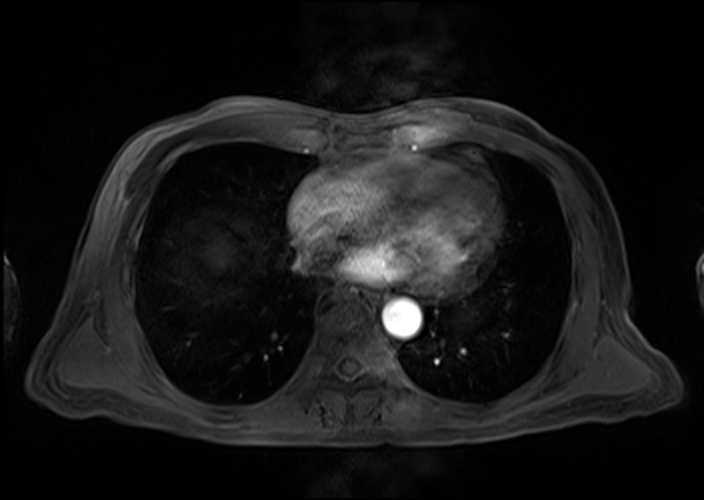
Gadoxetic acid (Gd-EOB-DTPA) enhanced liver MRI, hepatobiliary phase, axial slice.
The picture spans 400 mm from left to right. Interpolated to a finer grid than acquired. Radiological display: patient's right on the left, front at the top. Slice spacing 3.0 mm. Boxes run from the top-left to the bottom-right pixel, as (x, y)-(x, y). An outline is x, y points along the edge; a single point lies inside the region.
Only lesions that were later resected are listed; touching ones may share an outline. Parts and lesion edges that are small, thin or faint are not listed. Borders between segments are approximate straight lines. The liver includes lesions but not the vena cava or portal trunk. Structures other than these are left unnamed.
The liver lies at (200, 234)-(239, 279).